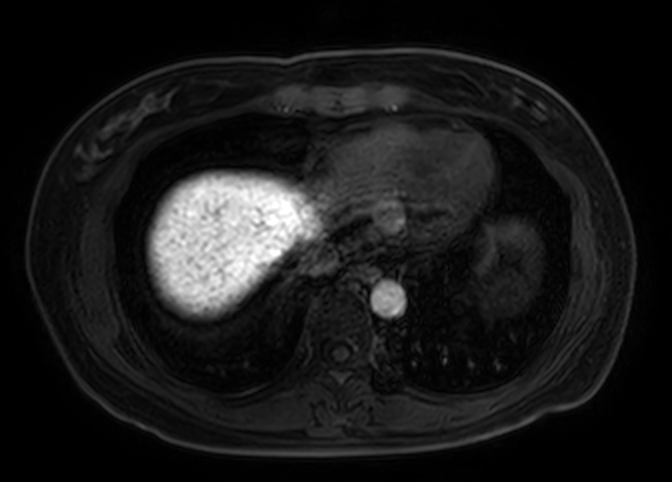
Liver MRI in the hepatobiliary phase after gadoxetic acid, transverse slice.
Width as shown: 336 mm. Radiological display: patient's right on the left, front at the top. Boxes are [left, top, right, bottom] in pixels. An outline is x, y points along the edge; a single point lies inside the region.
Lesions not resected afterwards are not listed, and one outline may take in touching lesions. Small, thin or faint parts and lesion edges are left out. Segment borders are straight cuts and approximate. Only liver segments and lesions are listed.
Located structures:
- Segment IV (left medial section): outline 214,174 265,178 293,192 299,200 305,231 287,247 280,247 172,199 182,184
- Segment VII (right posterior section, superior): outline 260,268 263,269 259,272 257,279 235,301 215,313 186,311 172,297 172,294 184,290 199,288
- Segment VIII (right anterior section, superior): outline 170,198 283,249 265,267 168,295 154,271 152,232 160,210